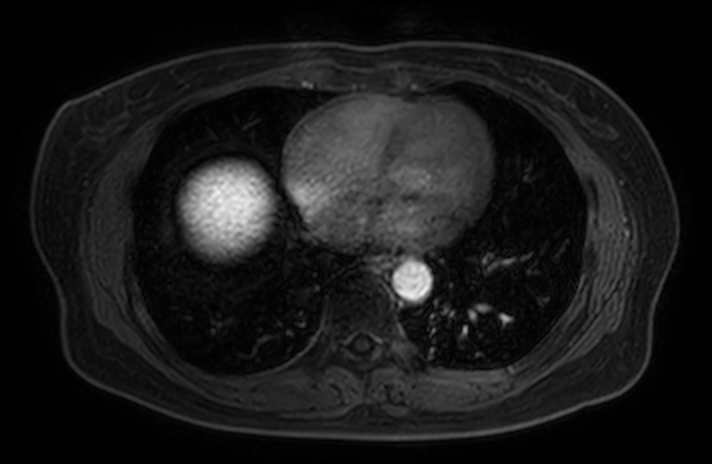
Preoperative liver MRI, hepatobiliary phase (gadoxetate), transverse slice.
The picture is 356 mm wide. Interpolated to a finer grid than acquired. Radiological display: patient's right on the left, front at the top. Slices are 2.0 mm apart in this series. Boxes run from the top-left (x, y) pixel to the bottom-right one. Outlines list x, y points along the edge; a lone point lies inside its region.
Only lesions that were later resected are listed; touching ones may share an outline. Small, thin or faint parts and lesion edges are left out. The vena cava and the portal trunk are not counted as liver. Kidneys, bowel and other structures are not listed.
The liver occupies outline 224,166 247,168 259,178 267,196 267,219 263,231 247,247 212,253 202,249 190,231 184,215 184,196 198,176.
This slice passes through no resected lesion.